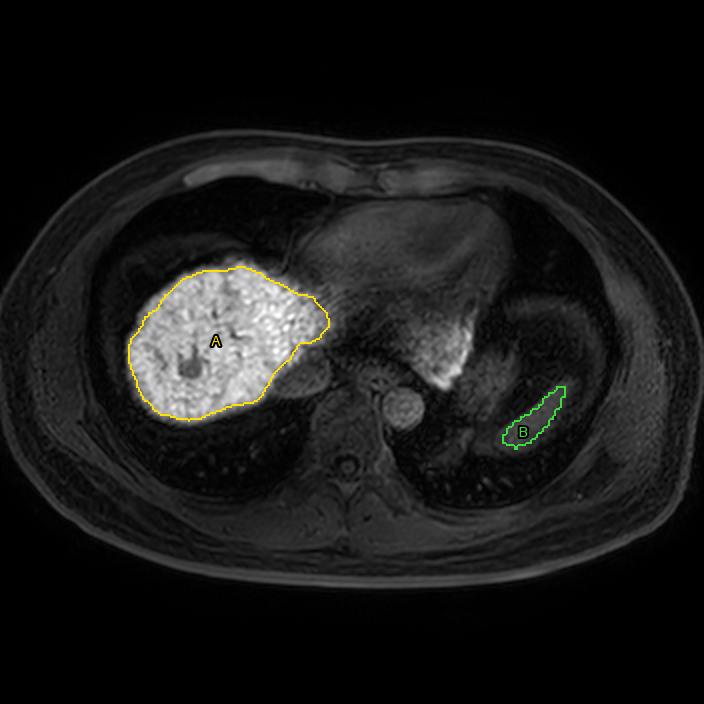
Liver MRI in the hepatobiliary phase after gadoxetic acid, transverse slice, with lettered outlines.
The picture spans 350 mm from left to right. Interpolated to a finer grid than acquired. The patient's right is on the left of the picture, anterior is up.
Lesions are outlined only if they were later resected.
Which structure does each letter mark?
A: liver
B: spleen